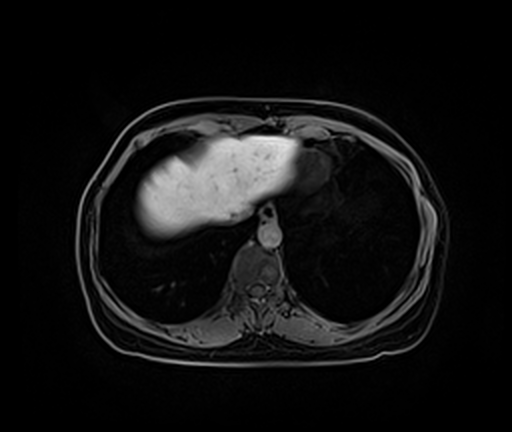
Gadoxetic acid (Gd-EOB-DTPA) enhanced liver MRI, hepatobiliary phase, transverse slice.
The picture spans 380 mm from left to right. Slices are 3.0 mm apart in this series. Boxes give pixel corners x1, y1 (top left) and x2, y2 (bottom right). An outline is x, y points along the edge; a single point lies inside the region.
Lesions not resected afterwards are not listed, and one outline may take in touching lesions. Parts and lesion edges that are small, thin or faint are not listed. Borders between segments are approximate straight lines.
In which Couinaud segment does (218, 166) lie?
S4.
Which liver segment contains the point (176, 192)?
S8.
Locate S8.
Outline 172,158 177,158 184,164 191,162 229,214 227,217 208,219 199,223 144,219 140,205 142,188 146,180.
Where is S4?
Outline 222,138 237,140 237,211 231,213 224,209 220,200 192,165 212,142.
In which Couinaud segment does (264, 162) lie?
S2.
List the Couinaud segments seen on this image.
S2, S4, S7 and S8.